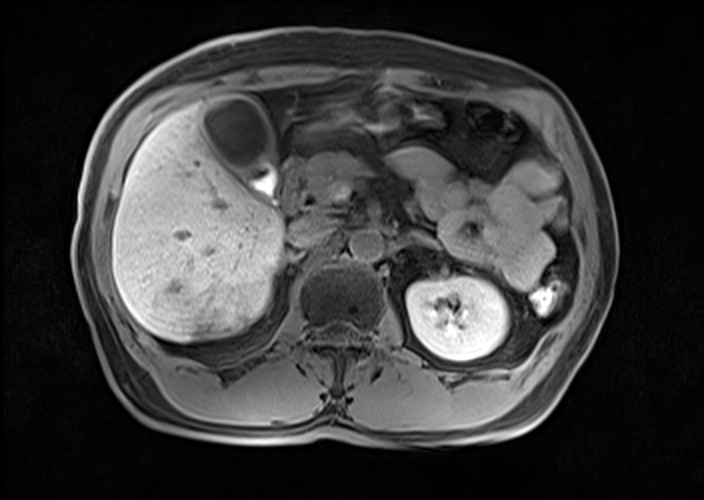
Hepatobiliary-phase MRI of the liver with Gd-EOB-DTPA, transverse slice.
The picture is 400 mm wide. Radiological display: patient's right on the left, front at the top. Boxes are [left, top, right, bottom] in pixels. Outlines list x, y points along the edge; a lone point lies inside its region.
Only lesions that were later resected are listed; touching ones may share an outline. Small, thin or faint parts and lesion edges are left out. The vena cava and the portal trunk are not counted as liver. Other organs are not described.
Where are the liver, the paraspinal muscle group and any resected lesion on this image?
The liver is seen at outline 198,100 201,100 201,131 211,155 254,200 275,212 281,222 281,247 269,278 269,301 257,319 249,327 227,335 188,341 162,337 150,331 128,309 114,277 114,226 128,170 144,140 168,116. The right paraspinal muscle group occupies outline 310,356 331,360 331,383 319,394 319,405 299,417 250,419 202,413 182,401 172,387 176,372 211,372 225,390 248,370 276,360 291,360 305,378 308,372 300,364. The left paraspinal muscle group lies at outline 360,358 369,366 370,386 386,364 397,362 433,376 446,390 470,382 505,382 509,395 495,409 465,421 429,427 366,425 346,411 350,401 344,387 346,368. The focal liver lesion is seen at outline 174,278 179,278 183,282 183,293 170,293 168,291 168,286 and outline 204,324 206,326 211,326 211,331 209,332 209,335 206,335 205,337 196,337 196,332, measuring 10 mm on this slice (largest piece), hypointense to the surrounding liver.